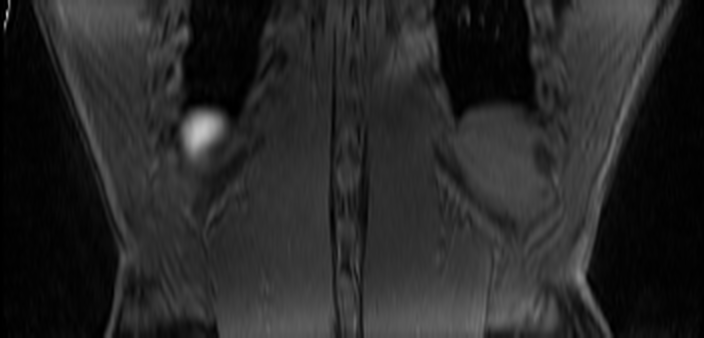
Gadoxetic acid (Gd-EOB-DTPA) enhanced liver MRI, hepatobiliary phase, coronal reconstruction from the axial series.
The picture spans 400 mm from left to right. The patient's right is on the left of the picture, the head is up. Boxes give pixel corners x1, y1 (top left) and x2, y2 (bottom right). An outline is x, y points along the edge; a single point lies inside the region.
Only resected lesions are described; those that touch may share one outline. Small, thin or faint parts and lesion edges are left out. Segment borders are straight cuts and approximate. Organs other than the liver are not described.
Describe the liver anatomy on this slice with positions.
Segment VII occupies outline 195,111 212,111 223,122 223,125 220,131 217,131 214,136 209,138 208,142 202,142 200,147 189,147 186,141 186,133.
This slice passes through no resected lesion.